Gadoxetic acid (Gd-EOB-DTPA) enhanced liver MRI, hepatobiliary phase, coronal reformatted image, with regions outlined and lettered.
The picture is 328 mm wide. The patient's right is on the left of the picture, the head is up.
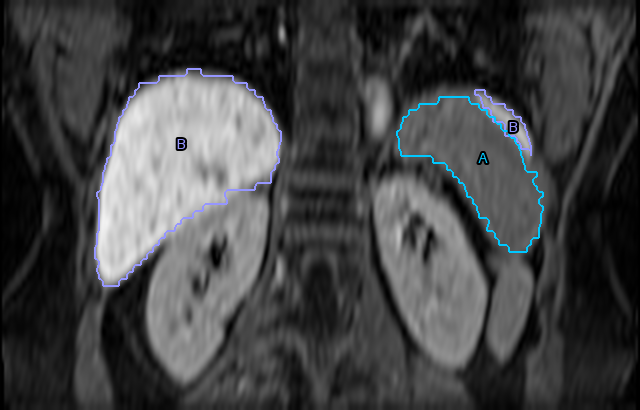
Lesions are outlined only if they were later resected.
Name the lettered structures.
A: spleen
B: liver